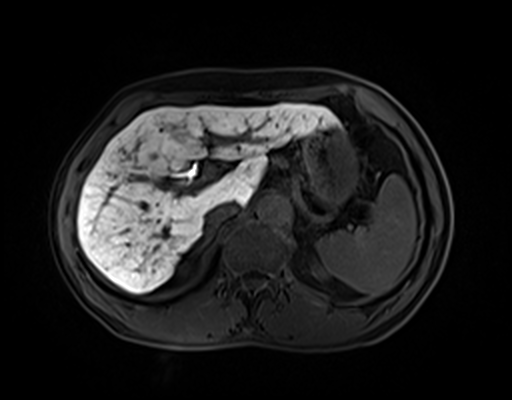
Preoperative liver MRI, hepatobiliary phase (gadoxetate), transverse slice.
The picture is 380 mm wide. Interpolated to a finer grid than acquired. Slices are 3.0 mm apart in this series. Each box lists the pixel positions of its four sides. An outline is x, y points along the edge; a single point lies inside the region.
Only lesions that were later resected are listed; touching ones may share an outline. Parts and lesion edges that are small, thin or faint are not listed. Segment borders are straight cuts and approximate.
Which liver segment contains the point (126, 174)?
Segment V.
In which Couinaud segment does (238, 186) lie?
Segment I.
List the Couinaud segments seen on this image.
Segments I, III, IV, V and VI.
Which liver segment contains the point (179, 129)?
Segment IV.
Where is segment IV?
Outline (196, 106) (205, 106) (207, 110) (207, 127) (203, 128) (199, 136) (199, 141) (205, 148) (205, 155) (185, 163) (153, 133) (134, 123) (140, 114) (156, 108).